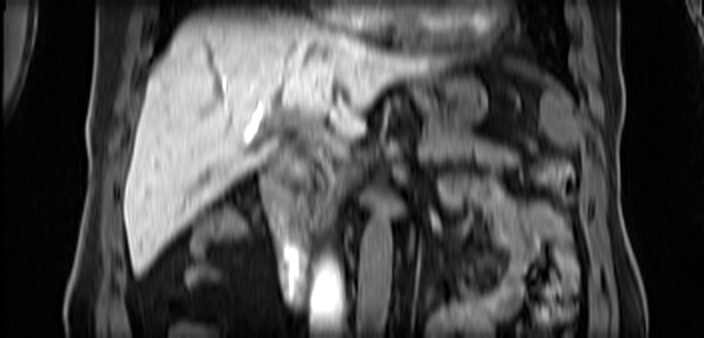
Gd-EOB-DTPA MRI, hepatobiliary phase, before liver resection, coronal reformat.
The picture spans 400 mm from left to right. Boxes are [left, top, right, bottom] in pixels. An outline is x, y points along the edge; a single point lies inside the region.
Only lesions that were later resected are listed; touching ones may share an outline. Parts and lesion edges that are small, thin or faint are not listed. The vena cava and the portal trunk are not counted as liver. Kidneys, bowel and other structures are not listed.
Liver: outline 190,11 273,11 324,32 333,48 383,58 426,58 439,64 439,72 407,73 385,83 363,112 367,130 358,142 337,142 328,120 320,126 273,126 281,135 267,143 265,157 197,210 163,244 145,273 135,274 124,191 138,122 152,70. The spleen is seen at [542, 90, 577, 147].
No lesion that was later resected is cut by this slice.